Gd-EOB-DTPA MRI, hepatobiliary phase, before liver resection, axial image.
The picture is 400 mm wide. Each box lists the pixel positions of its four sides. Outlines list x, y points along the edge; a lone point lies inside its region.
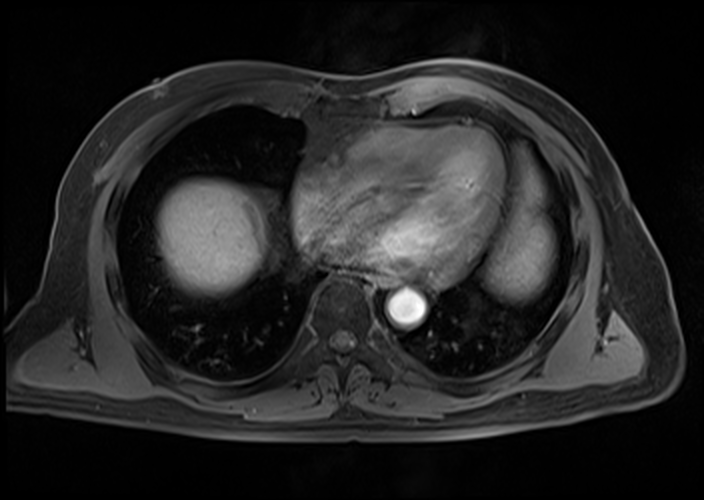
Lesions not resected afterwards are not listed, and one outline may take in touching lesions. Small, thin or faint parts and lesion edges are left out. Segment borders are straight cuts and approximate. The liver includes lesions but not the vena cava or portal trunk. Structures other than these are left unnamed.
{"liver": "left=162, top=182, right=259, bottom=289"}